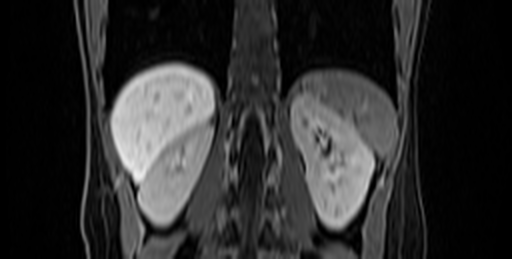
Hepatobiliary-phase MRI of the liver with Gd-EOB-DTPA, coronal reformat.
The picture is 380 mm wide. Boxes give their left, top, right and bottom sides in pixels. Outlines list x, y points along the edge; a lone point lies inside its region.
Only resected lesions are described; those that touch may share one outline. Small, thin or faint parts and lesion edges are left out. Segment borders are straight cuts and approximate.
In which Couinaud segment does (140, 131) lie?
S6.
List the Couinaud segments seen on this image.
S6 and S7.
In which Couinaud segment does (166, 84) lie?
S7.